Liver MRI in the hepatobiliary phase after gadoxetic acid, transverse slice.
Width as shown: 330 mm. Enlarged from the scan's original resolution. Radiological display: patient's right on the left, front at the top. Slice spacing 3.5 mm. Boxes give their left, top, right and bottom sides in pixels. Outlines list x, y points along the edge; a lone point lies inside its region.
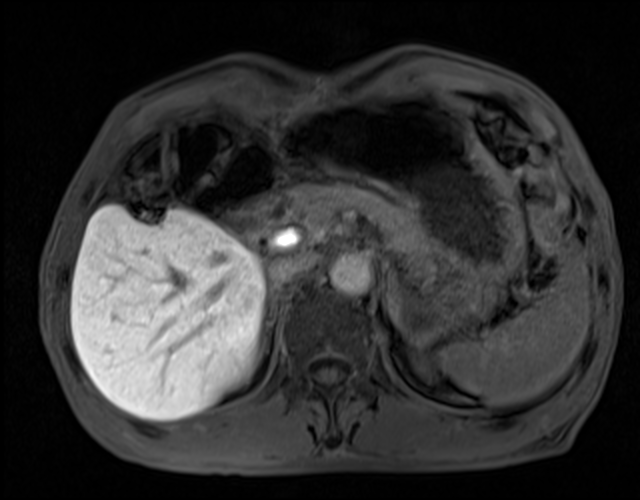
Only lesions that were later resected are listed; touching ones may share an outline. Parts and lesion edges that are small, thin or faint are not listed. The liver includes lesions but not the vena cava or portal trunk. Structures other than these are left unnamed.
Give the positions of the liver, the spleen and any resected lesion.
The liver occupies left=70, top=202, right=267, bottom=421. The spleen is seen at outline (576, 258) (587, 272) (583, 333) (573, 353) (539, 391) (498, 405) (452, 377) (440, 359) (442, 348) (456, 342) (483, 344) (504, 324) (537, 308).